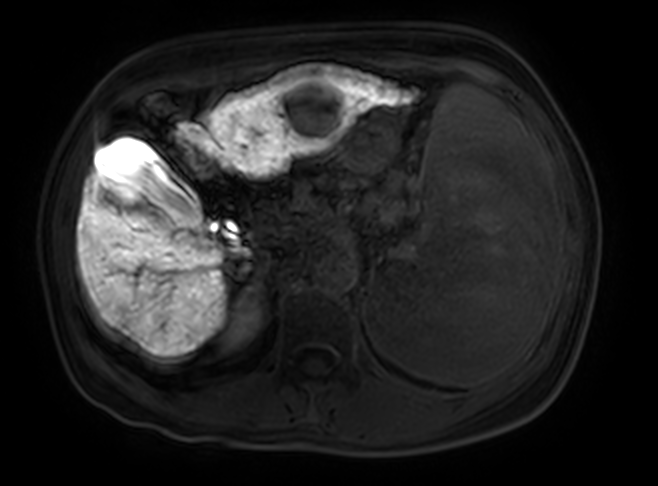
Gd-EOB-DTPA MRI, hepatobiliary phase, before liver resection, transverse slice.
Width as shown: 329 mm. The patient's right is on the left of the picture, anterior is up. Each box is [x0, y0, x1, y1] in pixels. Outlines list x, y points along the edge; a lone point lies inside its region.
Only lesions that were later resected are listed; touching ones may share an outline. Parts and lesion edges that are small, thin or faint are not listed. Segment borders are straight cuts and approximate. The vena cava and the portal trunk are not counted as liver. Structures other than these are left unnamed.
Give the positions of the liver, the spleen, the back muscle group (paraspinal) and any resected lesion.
Liver: box [78, 182, 225, 353] and outline 308,66 353,68 372,78 399,82 417,93 411,103 364,109 353,120 351,129 344,129 327,151 313,157 294,157 289,171 279,175 252,175 235,165 233,171 226,171 182,147 174,135 178,122 197,122 211,134 212,112 224,96 241,94 262,80. The spleen lies at [368, 88, 559, 385]. The right back muscle group (paraspinal) lies at [174, 372, 303, 425]. The left back muscle group (paraspinal) is seen at (377, 412). The lesion is seen at [282, 82, 343, 135], in segment 3, measuring 32 mm on this slice, hypointense relative to the liver.